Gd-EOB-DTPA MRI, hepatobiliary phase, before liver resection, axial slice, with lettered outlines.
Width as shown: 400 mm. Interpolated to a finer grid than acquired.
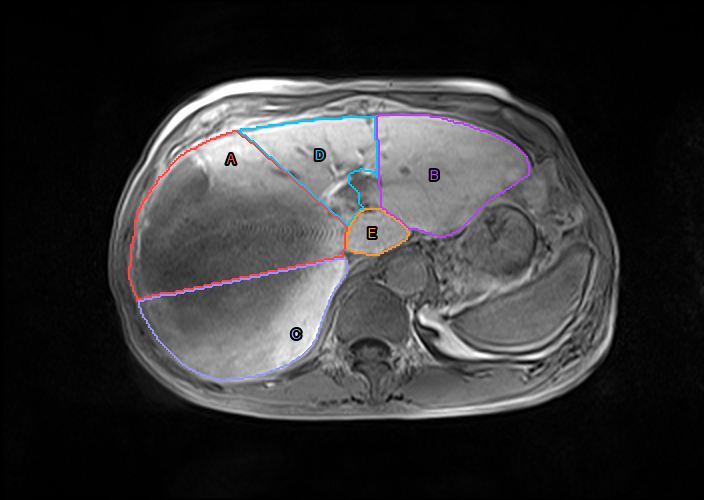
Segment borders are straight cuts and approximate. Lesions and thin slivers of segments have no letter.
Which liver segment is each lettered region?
A: S8
B: S2
C: S7
D: S4
E: S1